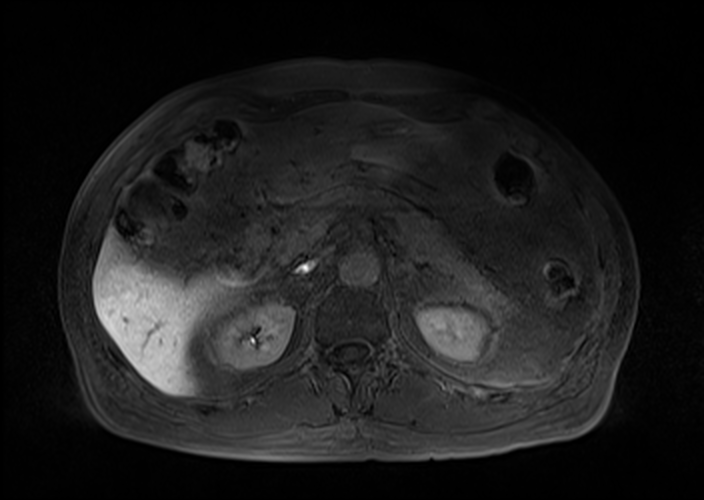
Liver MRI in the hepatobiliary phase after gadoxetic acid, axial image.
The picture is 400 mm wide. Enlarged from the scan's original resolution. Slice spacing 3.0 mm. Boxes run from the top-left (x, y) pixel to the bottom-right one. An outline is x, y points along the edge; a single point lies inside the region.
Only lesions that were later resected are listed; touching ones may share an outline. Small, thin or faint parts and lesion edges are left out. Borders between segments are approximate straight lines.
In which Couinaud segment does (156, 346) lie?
Segment 6.
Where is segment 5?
Outline 108,226 115,226 132,258 186,284 209,280 207,301 106,327 94,301 94,276.
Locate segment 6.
Outline 206,302 185,342 185,367 191,382 189,393 168,393 156,387 134,367 108,329.
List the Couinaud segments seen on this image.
Segments 5 and 6.